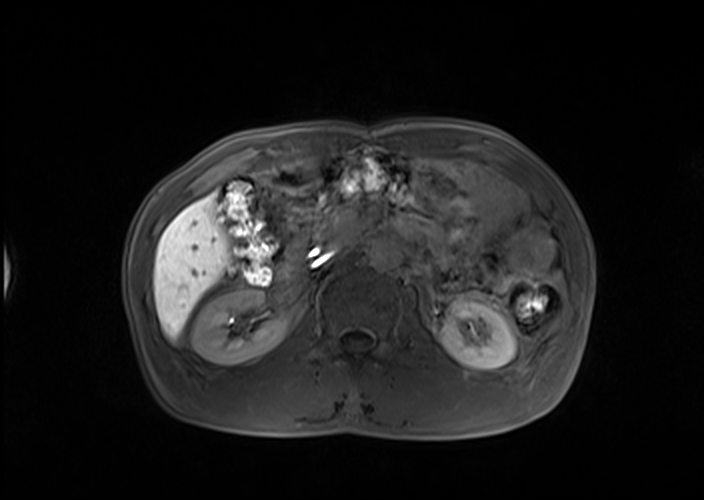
Gd-EOB-DTPA MRI, hepatobiliary phase, before liver resection, axial slice.
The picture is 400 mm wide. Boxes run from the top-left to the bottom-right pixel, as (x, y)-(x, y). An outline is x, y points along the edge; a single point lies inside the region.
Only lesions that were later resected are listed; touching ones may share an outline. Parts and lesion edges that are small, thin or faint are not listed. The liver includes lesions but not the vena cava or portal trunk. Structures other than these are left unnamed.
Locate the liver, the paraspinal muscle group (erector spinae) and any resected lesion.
The liver occupies outline (210, 192) (215, 194) (213, 213) (227, 242) (227, 259) (225, 267) (221, 268) (223, 275) (197, 300) (175, 343) (170, 343) (160, 329) (154, 305) (152, 264) (158, 240) (186, 206). The right paraspinal muscle group (erector spinae) is seen at outline (276, 364) (305, 364) (312, 368) (337, 364) (347, 372) (347, 387) (333, 402) (329, 415) (275, 425) (222, 415) (204, 399) (212, 386) (251, 378). The left paraspinal muscle group (erector spinae) is seen at outline (370, 366) (384, 370) (435, 368) (455, 374) (466, 382) (497, 382) (511, 386) (511, 389) (497, 407) (479, 421) (441, 427) (416, 425) (407, 419) (392, 423) (376, 419) (372, 415) (372, 404) (364, 399) (360, 380).
No lesion that was later resected is cut by this slice.